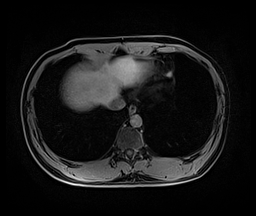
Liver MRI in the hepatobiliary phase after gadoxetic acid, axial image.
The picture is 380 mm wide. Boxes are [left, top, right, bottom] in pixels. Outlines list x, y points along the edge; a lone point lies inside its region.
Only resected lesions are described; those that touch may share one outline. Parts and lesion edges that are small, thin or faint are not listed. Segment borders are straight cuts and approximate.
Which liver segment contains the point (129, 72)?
Couinaud segment II.
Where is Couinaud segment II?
Outline 125,57 129,57 135,62 138,63 143,69 143,75 142,79 138,82 135,82 130,85 119,86 116,61.
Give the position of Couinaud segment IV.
Outline 114,62 115,62 116,68 118,91 117,95 111,99 97,88 71,72 71,70 74,68 97,70 105,64.
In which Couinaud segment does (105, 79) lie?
Couinaud segment IV.
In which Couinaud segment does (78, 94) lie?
Couinaud segment VIII.
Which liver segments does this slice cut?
Couinaud segments II, IV and VIII.